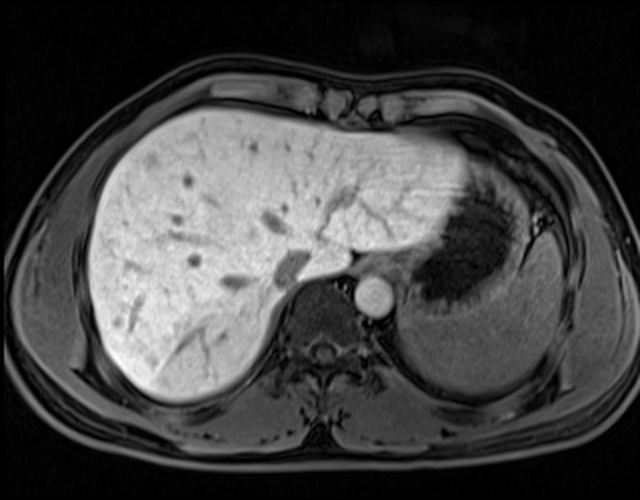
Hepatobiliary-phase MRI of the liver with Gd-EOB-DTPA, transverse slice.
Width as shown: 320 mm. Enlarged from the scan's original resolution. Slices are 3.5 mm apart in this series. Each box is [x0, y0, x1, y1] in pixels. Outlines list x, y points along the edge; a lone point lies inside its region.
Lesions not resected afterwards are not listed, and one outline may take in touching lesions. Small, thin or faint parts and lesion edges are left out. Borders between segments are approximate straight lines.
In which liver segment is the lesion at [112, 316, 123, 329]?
Segment 7.
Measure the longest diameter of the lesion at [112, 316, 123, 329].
About 8 mm.
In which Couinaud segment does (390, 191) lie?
Segment 2.
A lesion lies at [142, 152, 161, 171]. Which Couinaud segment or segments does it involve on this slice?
Segment 8.
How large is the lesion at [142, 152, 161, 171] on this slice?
About 11 mm.
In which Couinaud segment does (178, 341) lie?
Segment 7.
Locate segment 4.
Outline 210,108 253,112 341,132 333,191 321,237 310,237 298,245 186,119 190,112.
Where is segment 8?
Outline 180,116 185,116 299,249 290,251 279,262 273,277 90,283 90,242 98,204 112,170 142,138.
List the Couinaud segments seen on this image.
Segments 1, 2, 4, 7 and 8.
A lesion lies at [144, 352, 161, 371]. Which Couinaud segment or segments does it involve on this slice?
Segment 7.
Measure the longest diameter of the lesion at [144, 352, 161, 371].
About 11 mm.
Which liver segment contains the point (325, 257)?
Segment 1.